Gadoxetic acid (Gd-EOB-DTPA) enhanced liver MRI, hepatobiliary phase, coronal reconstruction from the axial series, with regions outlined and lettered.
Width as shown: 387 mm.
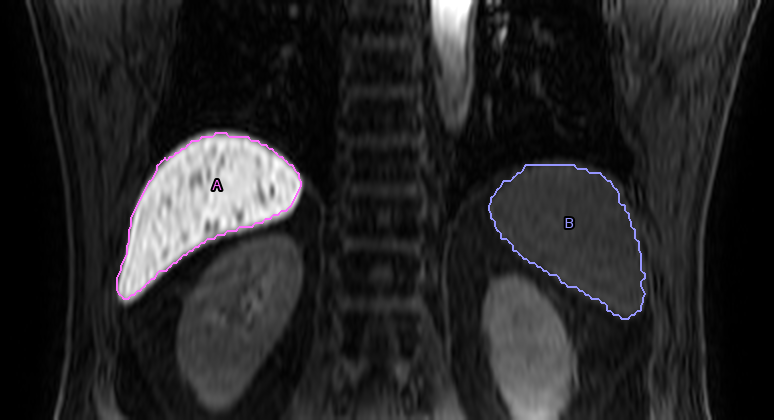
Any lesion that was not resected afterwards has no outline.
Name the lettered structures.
A: liver
B: spleen